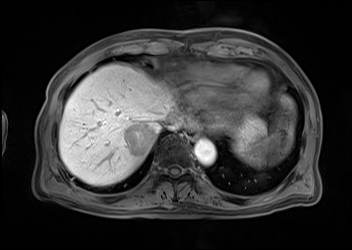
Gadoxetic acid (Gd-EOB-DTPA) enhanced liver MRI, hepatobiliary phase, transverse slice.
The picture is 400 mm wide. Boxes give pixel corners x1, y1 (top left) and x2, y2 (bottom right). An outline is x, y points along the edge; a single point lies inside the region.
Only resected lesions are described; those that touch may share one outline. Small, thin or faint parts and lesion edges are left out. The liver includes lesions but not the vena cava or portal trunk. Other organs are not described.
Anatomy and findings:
- Liver: outline 115,63 141,71 149,80 168,90 171,93 171,110 159,122 160,133 144,155 140,164 127,177 116,183 101,186 88,183 68,170 61,158 58,131 63,107 78,83 90,73 and outline 255,116 258,117 259,119 260,118 261,121 264,124 264,134 261,136 256,142 251,144 250,146 236,152 233,146 235,144 235,138 238,130 237,129 249,119
- Spleen: outline 258,148 265,149 267,152 267,154 265,157 261,159 260,163 257,164 256,163 252,163 249,160 249,154 252,150
- Lesion: outline 143,122 154,130 155,135 149,148 144,154 134,156 130,153 127,143 124,139 124,132 132,124 140,124; measuring 40 mm on this slice; hypointense to the surrounding liver